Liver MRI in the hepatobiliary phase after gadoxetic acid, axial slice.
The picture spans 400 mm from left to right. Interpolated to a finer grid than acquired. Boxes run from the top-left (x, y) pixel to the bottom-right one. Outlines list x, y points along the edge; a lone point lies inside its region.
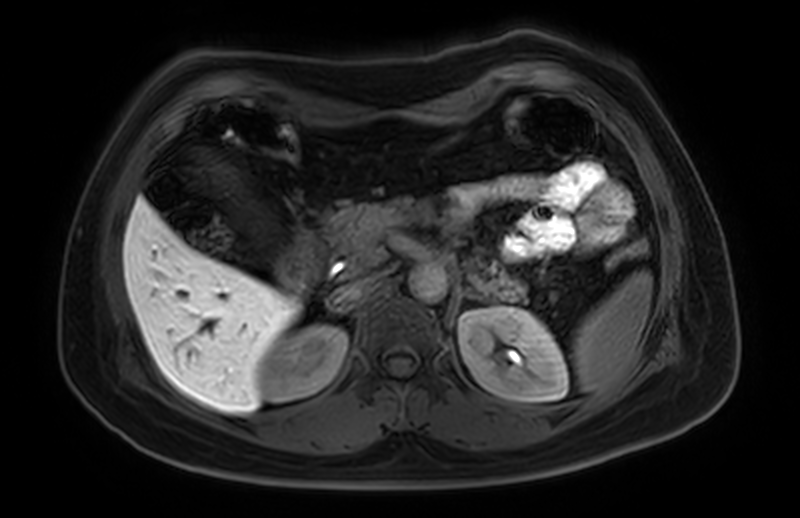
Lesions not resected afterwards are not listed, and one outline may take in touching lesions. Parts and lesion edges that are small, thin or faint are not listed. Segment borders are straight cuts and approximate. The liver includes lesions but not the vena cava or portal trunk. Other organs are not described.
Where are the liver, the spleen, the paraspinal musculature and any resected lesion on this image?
The liver occupies outline 138,198 190,250 267,286 291,310 291,317 257,362 257,405 253,409 218,409 178,387 156,363 124,279 124,236. Spleen: outline 640,272 651,278 641,333 619,369 599,387 586,389 578,363 580,330. Right paraspinal musculature: outline 354,384 359,388 361,401 368,406 376,403 378,392 395,394 397,415 393,421 383,422 377,439 357,447 344,445 333,451 314,451 278,445 256,433 260,426 278,420 319,416. The left paraspinal musculature is seen at (457, 420).
This slice passes through no resected lesion.